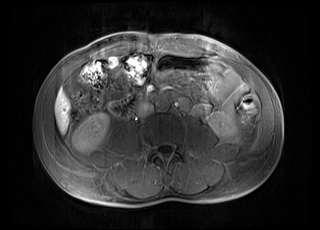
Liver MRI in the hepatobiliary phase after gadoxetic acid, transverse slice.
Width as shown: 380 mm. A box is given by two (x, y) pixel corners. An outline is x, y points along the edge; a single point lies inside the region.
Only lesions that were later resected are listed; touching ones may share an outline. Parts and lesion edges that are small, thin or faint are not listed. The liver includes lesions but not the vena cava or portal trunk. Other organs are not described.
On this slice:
- Liver: outline (60, 90) (61, 90) (68, 104) (68, 108) (67, 109) (68, 122) (64, 132) (61, 131) (58, 125) (57, 119) (56, 118) (56, 113) (55, 112) (56, 100)
- Right paraspinal muscle group (erector spinae): outline (140, 159) (141, 159) (141, 164) (151, 168) (158, 179) (156, 188) (152, 192) (142, 196) (133, 197) (117, 192) (106, 184) (105, 172) (107, 170) (120, 170) (122, 167) (129, 165) (135, 166)
- Left paraspinal muscle group (erector spinae): outline (197, 159) (205, 160) (215, 165) (219, 163) (222, 170) (220, 177) (215, 184) (206, 186) (198, 192) (183, 193) (177, 191) (173, 187) (173, 184) (171, 183) (175, 168) (179, 164) (183, 164) (188, 160)
No resected lesion lies on this slice.